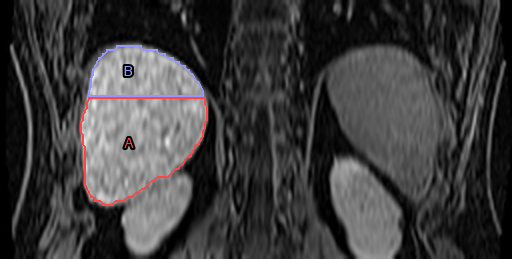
Gadoxetic acid (Gd-EOB-DTPA) enhanced liver MRI, hepatobiliary phase, coronal reformat, with lettered outlines.
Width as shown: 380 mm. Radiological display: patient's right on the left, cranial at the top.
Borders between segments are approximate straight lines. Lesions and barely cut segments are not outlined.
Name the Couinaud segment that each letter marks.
A: segment VI
B: segment VII